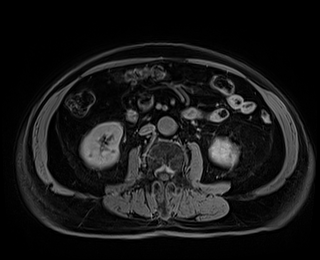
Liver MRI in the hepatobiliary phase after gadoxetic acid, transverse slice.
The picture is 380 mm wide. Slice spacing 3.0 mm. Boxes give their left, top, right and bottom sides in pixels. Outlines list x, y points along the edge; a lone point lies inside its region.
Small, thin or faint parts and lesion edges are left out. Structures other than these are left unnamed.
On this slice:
- Right paraspinal musculature: outline (140, 189) (143, 193) (144, 204) (146, 203) (146, 194) (153, 195) (156, 212) (152, 217) (137, 215) (132, 211) (127, 212) (126, 215) (123, 216) (103, 204) (105, 197) (115, 192) (121, 196)
- Left paraspinal musculature: outline (180, 189) (183, 191) (190, 189) (207, 197) (220, 197) (227, 203) (228, 211) (218, 219) (209, 221) (196, 220) (200, 216) (196, 213) (187, 218) (178, 217) (171, 213) (168, 214) (166, 210) (168, 198) (175, 192) (178, 194)